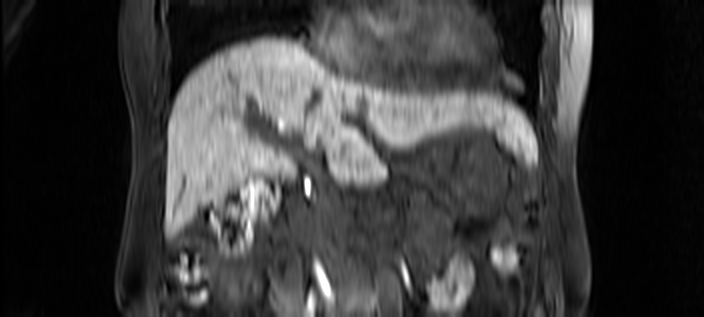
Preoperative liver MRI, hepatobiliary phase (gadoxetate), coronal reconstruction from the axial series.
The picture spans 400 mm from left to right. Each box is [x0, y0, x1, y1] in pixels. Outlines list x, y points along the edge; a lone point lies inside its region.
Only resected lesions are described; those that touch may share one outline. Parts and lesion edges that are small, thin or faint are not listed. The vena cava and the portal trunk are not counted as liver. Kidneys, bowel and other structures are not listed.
The liver lies at outline 255,37 288,37 333,79 516,106 537,162 525,163 487,121 391,147 358,111 339,120 359,128 387,170 384,184 339,184 324,147 267,136 267,148 297,165 294,179 255,179 197,200 165,237 168,128 180,91 209,58.
No resected lesion lies on this slice.